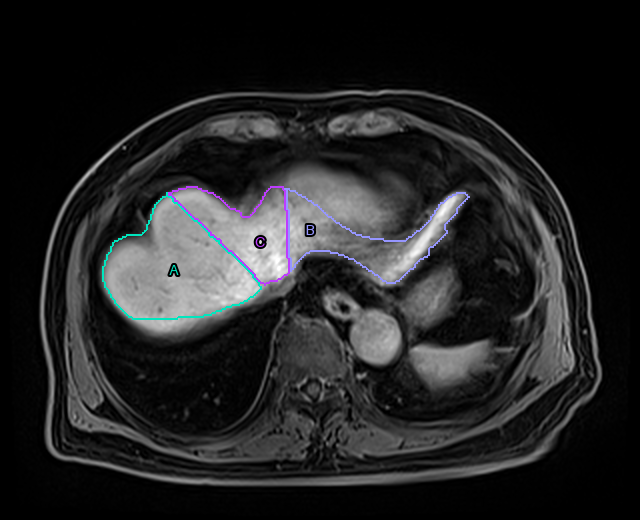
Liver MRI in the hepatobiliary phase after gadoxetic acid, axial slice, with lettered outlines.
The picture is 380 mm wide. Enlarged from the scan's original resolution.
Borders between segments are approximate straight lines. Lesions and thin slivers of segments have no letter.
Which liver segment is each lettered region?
A: segment VIII
B: segment II
C: segment IV